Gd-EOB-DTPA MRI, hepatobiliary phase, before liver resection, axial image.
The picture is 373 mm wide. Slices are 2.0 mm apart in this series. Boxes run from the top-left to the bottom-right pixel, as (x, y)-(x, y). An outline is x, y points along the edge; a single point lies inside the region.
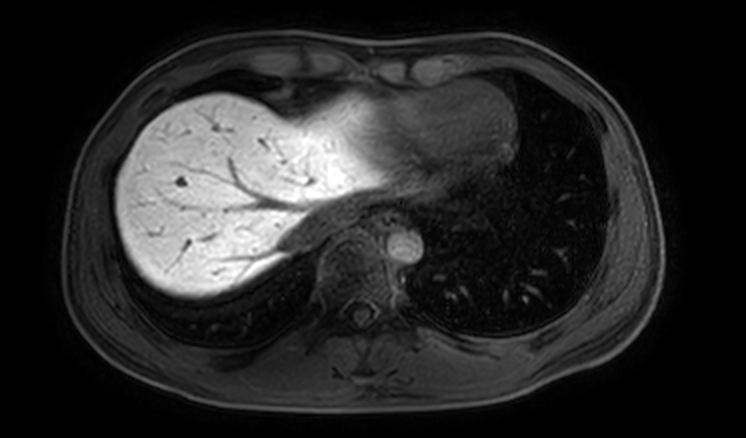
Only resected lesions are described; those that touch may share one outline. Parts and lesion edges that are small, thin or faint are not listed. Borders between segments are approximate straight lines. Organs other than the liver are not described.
{"segment II (left lateral section, superior)": "(304, 92)-(387, 201)", "segment IV (left medial section)": "outline (224, 88) (239, 92) (246, 100) (255, 100) (272, 114) (303, 116) (311, 203) (298, 201) (158, 115) (176, 104)", "segment VII (right posterior section, superior)": "outline (280, 246) (287, 246) (289, 253) (277, 265) (251, 283) (215, 295) (166, 295) (152, 289) (144, 275)", "segment VIII (right anterior section, superior)": "outline (154, 114) (303, 202) (307, 206) (303, 221) (289, 232) (285, 245) (159, 273) (142, 273) (122, 245) (116, 190) (122, 166) (132, 153) (142, 126)"}
This slice passes through no resected lesion.